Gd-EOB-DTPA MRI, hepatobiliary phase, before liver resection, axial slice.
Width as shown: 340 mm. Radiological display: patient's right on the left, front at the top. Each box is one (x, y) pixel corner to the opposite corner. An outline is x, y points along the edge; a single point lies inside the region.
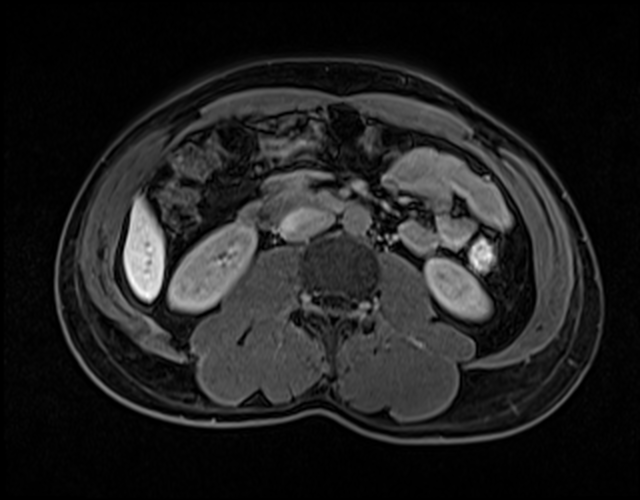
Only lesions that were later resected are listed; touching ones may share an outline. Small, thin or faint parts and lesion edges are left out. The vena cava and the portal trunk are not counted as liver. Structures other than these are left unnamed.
{"liver": "(124, 202) to (163, 299)", "right paraspinal muscle group (erector spinae)": "(198, 320) to (321, 403)", "left paraspinal muscle group (erector spinae)": "(338, 324) to (457, 419)"}
No resected lesion lies on this slice.